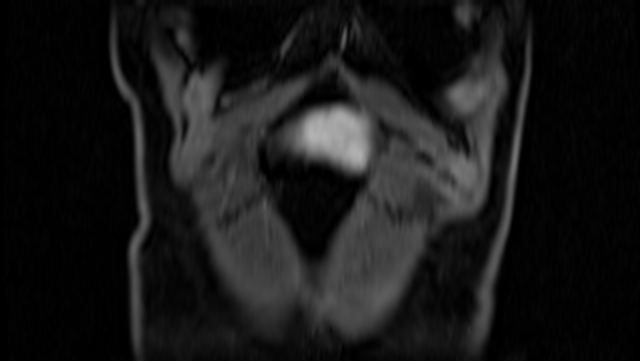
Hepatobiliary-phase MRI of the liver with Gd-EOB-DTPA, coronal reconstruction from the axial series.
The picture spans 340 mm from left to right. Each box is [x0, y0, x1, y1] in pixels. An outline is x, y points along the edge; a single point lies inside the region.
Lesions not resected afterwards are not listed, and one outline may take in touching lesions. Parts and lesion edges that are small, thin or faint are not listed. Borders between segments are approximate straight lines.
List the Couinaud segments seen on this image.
S3.
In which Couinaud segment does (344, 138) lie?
S3.